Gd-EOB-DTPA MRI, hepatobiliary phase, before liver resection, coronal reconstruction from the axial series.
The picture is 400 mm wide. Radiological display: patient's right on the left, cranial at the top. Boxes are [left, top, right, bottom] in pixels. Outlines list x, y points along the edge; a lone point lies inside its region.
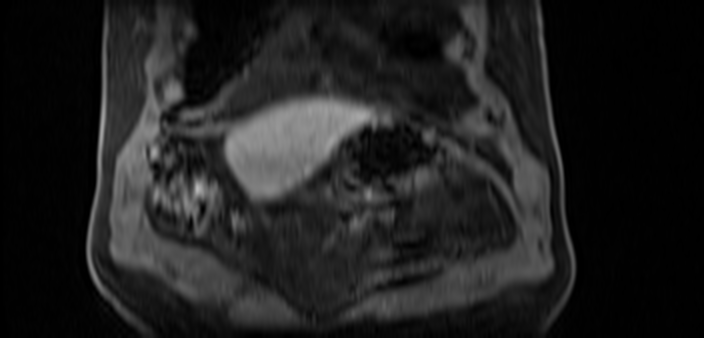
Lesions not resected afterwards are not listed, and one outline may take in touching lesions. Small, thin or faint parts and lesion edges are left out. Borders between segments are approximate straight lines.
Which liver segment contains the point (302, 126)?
Segment 2.
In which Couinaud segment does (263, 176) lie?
Segment 3.
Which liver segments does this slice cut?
Segments 2 and 3.